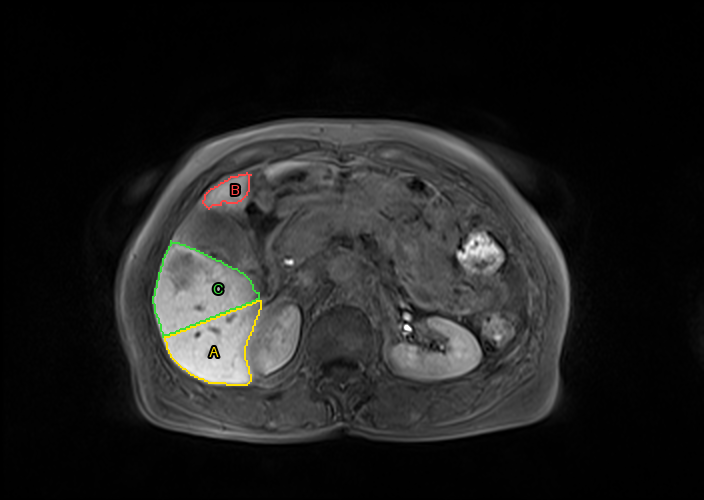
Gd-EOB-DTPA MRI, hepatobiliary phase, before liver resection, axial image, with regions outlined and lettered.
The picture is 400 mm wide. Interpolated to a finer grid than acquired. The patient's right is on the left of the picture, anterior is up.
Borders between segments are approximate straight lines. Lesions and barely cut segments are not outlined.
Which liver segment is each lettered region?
A: segment VI
B: segment IV
C: segment V